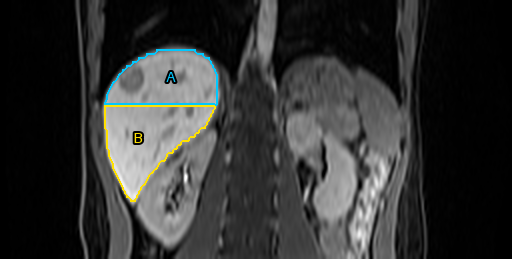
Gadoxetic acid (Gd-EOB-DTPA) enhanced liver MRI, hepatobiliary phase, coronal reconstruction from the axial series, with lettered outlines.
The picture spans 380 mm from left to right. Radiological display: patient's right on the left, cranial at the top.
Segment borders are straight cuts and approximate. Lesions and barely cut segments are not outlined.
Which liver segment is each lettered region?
A: segment VII
B: segment VI